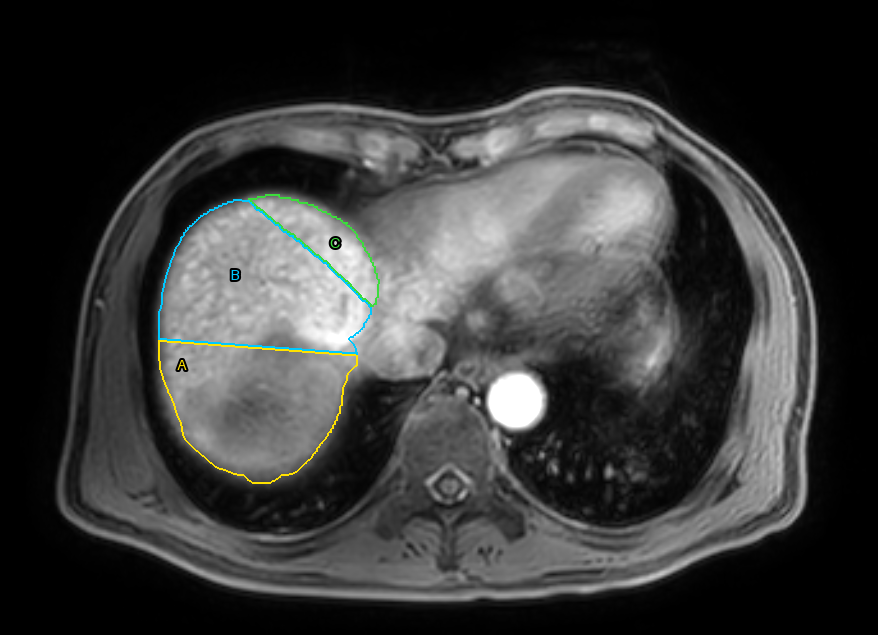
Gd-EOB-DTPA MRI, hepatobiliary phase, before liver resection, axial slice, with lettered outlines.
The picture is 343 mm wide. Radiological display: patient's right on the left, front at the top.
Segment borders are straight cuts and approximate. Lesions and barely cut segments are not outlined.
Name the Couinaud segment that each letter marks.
A: segment VII
B: segment VIII
C: segment IV